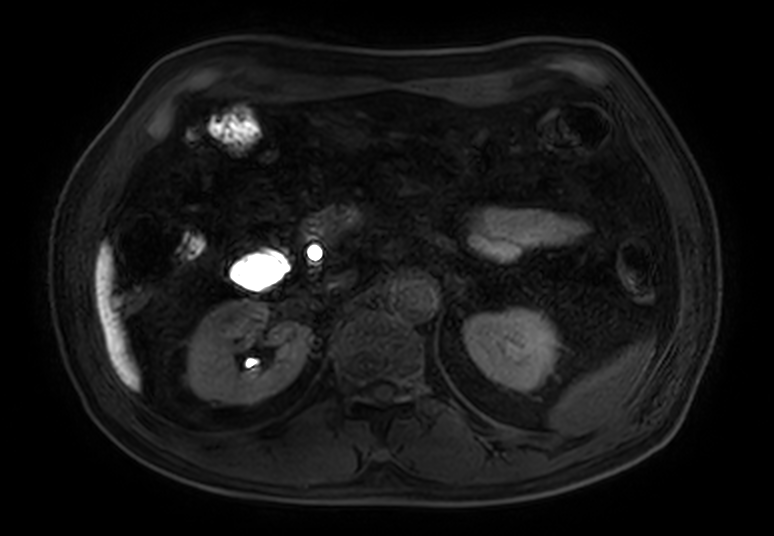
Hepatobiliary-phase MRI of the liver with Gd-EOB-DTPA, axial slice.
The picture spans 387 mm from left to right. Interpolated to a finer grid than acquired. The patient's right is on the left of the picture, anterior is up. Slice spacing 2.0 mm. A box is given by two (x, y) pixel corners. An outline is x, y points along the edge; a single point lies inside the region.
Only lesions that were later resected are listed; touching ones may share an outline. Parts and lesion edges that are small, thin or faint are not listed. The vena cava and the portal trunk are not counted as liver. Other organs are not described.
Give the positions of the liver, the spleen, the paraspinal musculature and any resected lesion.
The liver is seen at outline (104, 248) (107, 248) (109, 254) (105, 274) (105, 293) (115, 320) (115, 333) (121, 346) (121, 361) (131, 376) (131, 383) (122, 381) (122, 374) (112, 357) (108, 330) (102, 323) (98, 307) (96, 297) (98, 260). The spleen is seen at outline (644, 338) (651, 338) (655, 349) (629, 399) (593, 429) (554, 429) (552, 408) (564, 390). The right paraspinal musculature is seen at (212, 402)-(371, 481). The left paraspinal musculature is seen at outline (426, 398) (439, 398) (457, 410) (463, 421) (494, 450) (535, 452) (543, 454) (547, 461) (521, 477) (489, 481) (456, 481) (416, 473) (398, 457) (388, 438) (392, 422) (402, 414) (413, 416) (418, 402) (425, 402).
No lesion that was later resected is cut by this slice.